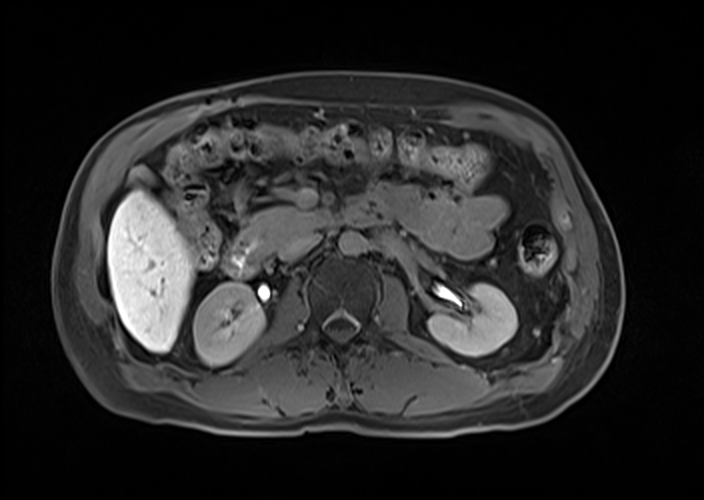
Gadoxetic acid (Gd-EOB-DTPA) enhanced liver MRI, hepatobiliary phase, axial slice.
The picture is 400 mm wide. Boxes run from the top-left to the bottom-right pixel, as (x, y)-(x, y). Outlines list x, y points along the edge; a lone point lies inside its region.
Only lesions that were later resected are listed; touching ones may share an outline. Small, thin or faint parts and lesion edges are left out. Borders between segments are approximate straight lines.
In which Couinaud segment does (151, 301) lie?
Segment VI (right posterior section, inferior).
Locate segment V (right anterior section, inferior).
Outline (138, 186) (157, 200) (175, 224) (193, 256) (193, 267) (108, 267) (112, 216) (124, 198).
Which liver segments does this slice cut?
Segments V and VI.
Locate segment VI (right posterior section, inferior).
Outline (108, 268) (195, 268) (189, 299) (177, 326) (175, 343) (169, 351) (142, 347) (126, 329) (112, 297).